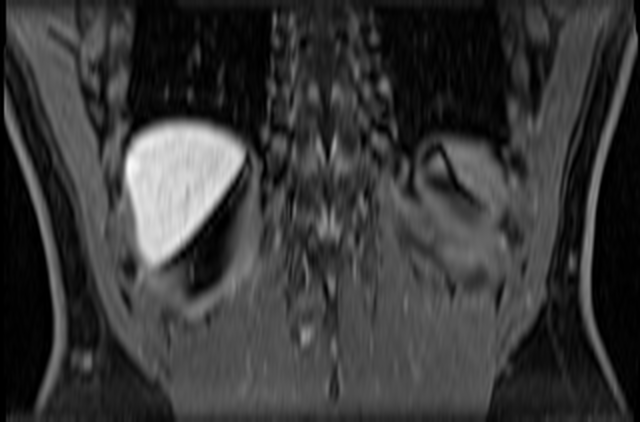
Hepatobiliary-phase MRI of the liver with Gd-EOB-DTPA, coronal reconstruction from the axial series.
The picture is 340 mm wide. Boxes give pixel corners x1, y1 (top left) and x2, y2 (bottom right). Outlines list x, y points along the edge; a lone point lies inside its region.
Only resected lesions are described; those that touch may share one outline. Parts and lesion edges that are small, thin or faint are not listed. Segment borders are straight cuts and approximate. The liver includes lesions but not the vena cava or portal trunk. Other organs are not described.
The liver lies at x1=126 y1=125 x2=241 y2=263. The spleen is seen at outline 451,145 470,145 471,156 480,158 487,171 496,171 497,176 493,179 493,183 506,185 507,189 471,190 470,186 464,183 464,173 458,159 450,156.
This slice passes through no resected lesion.